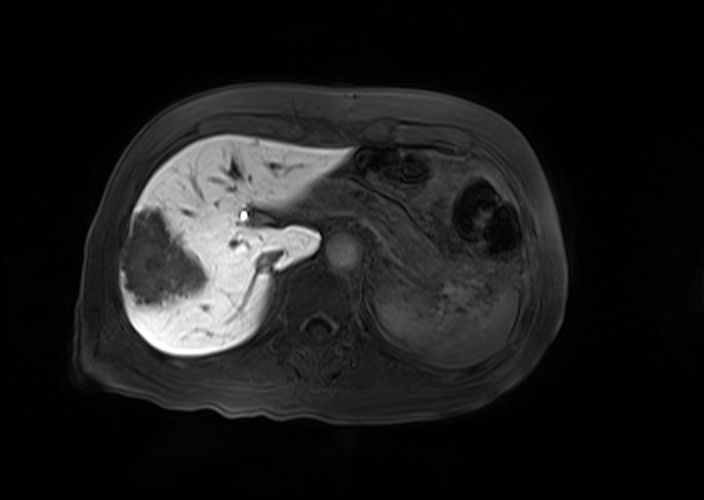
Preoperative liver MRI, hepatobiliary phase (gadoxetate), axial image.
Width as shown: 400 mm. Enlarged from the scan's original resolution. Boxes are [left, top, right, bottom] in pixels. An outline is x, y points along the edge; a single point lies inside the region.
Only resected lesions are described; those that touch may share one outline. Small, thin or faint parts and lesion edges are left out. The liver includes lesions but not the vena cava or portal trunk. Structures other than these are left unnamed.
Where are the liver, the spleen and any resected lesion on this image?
The liver occupies outline 220,134 243,134 308,148 353,149 291,205 250,205 241,214 250,228 307,226 321,236 313,255 285,269 274,269 283,249 257,254 255,269 267,272 267,299 253,333 221,349 166,353 152,345 126,315 118,287 122,236 130,208 158,166 186,146. The spleen lies at outline 508,294 515,296 513,319 497,347 461,363 444,363 428,355 426,344 430,338 443,338 466,324 479,324 482,318 490,315 492,306. The hepatic lesion lies at outline 152,206 163,210 165,227 171,237 190,258 195,258 207,281 197,293 168,293 159,303 138,303 136,296 124,287 126,274 122,269 122,258 136,214, measuring 57 mm on this slice, hypointense to the surrounding liver.